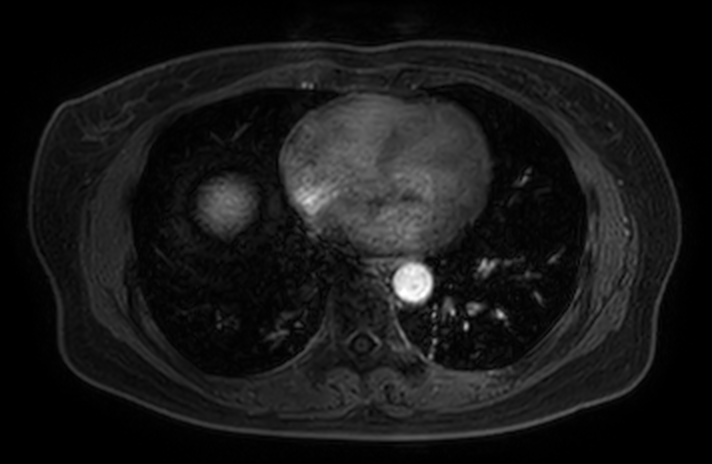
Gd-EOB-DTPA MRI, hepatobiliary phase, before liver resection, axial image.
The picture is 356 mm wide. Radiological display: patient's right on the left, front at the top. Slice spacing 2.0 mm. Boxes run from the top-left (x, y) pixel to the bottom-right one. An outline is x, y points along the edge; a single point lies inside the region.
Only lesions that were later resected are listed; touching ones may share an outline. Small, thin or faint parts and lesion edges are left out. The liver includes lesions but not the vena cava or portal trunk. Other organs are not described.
The liver occupies outline 222,186 235,188 245,200 241,215 229,223 216,223 208,215 210,194.